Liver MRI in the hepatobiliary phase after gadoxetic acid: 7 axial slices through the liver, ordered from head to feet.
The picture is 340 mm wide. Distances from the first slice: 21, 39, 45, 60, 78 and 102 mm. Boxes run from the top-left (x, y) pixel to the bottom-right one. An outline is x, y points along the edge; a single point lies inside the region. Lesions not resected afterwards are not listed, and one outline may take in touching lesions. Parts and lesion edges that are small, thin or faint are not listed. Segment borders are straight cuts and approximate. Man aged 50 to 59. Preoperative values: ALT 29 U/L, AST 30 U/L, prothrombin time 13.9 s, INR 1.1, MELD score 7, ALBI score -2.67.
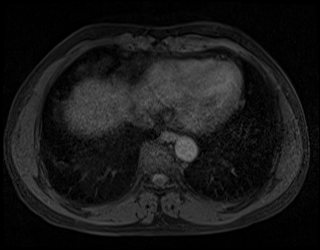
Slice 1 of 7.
Cuts segments IV and VIII.
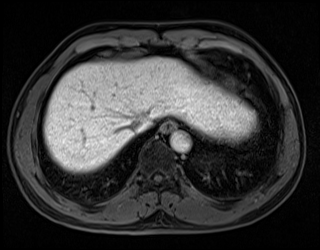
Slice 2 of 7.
Cuts segments I, II, IV, VII and VIII.
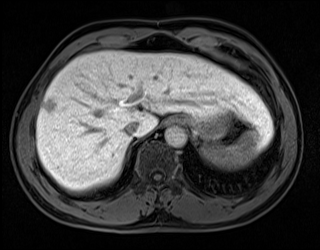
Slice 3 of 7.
Cuts segments I, II, IV, VII and VIII. Lesion at (41, 97) to (57, 114), lying in segment VIII, measuring 19 mm on this slice, hypointense relative to the liver.
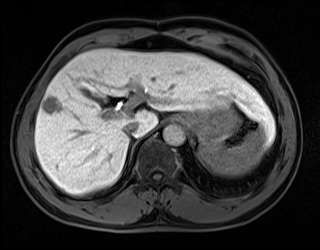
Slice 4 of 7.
Cuts segments I, II, IV, VII and VIII. Lesion at (41, 95) to (65, 116), in segment VIII, measuring 27 mm on this slice, hypointense to the surrounding liver.
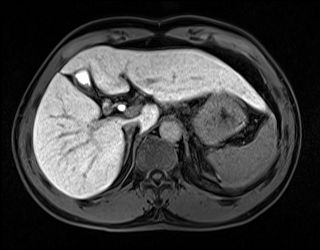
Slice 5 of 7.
Cuts segments I, III, IV, V and VI.
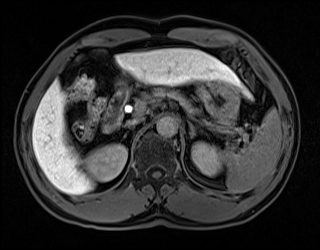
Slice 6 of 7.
Cuts segments III, V and VI.
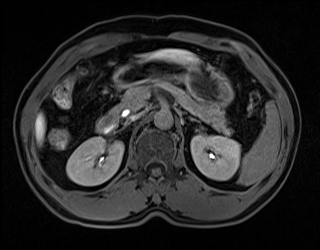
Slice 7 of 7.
Cuts the liver.
Summary: lesion in segment VIII, up to 31 mm across; later resected. Pathology after resection: hepatocellular carcinoma with intrahepatic cholangiocarcinoma. Pathology of the surrounding liver: fibrosis or cirrhosis.
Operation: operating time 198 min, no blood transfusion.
Outcome: no grade B/C post-hepatectomy liver failure.